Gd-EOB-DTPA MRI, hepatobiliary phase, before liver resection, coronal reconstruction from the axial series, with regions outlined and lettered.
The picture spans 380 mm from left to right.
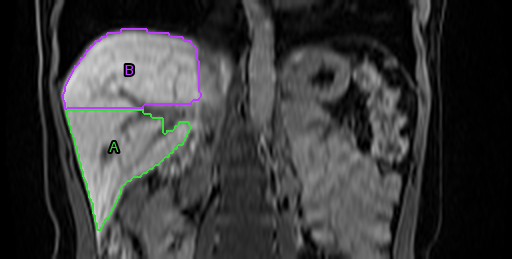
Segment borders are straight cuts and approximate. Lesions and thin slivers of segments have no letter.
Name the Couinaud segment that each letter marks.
A: segment 5
B: segment 8